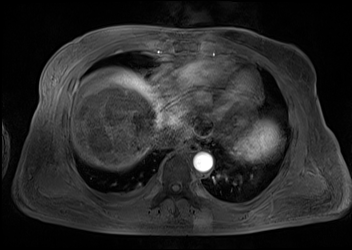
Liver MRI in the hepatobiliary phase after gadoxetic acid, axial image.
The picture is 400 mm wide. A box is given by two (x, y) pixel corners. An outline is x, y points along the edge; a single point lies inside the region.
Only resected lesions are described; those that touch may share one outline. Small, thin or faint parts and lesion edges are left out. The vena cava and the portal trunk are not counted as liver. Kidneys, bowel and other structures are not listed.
The liver occupies (70, 72)-(161, 170) and (238, 121)-(279, 160). Liver lesion: (73, 83)-(155, 164), longest diameter 100 mm here, hypointense to the surrounding liver.